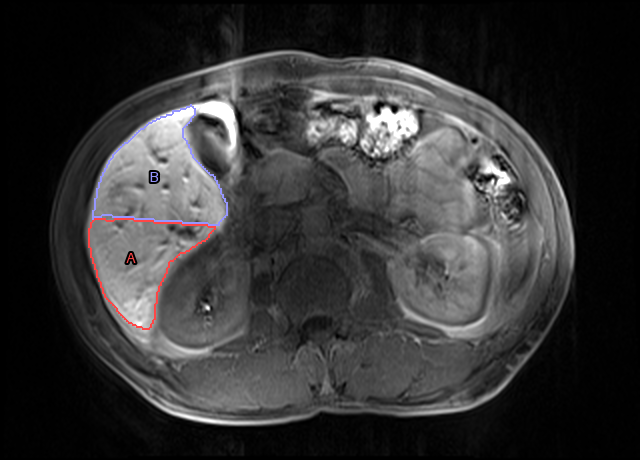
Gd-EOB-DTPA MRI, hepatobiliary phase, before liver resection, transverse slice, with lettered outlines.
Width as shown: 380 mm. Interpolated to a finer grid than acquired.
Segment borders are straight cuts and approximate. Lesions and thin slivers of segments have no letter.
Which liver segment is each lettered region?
A: Couinaud segment VI
B: Couinaud segment V